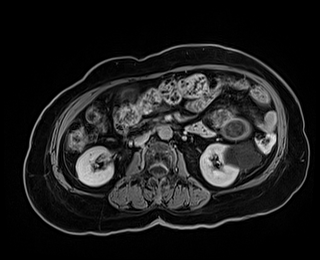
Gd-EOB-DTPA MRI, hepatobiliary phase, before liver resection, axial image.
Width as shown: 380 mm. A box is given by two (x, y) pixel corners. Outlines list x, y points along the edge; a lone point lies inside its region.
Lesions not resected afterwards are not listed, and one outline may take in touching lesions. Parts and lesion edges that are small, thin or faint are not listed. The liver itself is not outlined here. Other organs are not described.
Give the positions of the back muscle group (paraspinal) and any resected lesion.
Right back muscle group (paraspinal): outline (134, 184) (139, 186) (142, 191) (148, 187) (148, 184) (152, 187) (153, 197) (147, 201) (147, 205) (144, 208) (134, 207) (130, 201) (127, 203) (127, 207) (115, 206) (110, 202) (108, 199) (110, 193). The left back muscle group (paraspinal) occupies outline (167, 185) (173, 189) (179, 185) (207, 191) (210, 194) (209, 199) (194, 209) (188, 204) (172, 209) (161, 197) (163, 188).